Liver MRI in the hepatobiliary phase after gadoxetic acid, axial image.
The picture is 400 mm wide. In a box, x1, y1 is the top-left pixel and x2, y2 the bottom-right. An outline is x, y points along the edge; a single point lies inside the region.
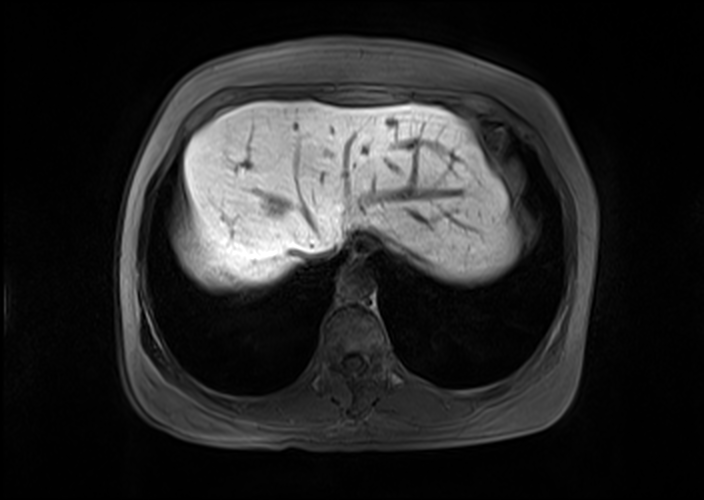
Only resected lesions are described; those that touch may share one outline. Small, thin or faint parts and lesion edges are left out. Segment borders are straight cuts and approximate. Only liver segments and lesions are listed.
Segment II: x1=346 y1=104 x2=515 y2=277. Segment IV lies at outline 272,102 351,110 347,227 329,247 250,109 250,106. Segment VII lies at outline 180,226 295,254 297,261 267,281 206,283 196,277 184,261 176,239. Segment VIII occupies outline 238,108 251,110 327,249 296,255 180,225 186,211 184,178 180,171 184,152 202,126 224,112.
No lesion that was later resected is cut by this slice.